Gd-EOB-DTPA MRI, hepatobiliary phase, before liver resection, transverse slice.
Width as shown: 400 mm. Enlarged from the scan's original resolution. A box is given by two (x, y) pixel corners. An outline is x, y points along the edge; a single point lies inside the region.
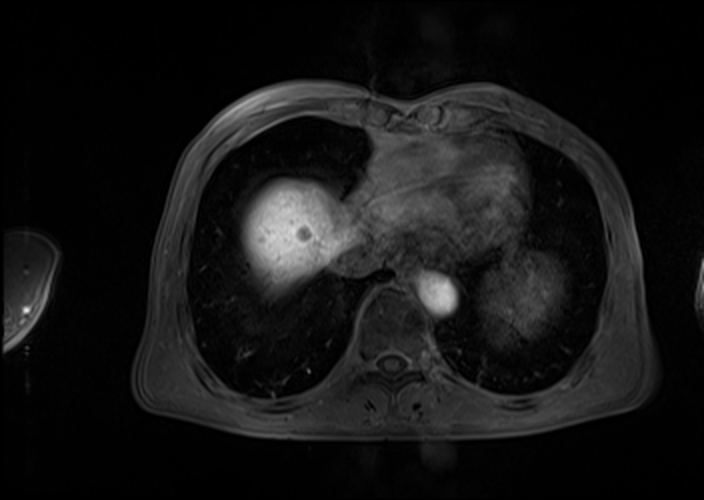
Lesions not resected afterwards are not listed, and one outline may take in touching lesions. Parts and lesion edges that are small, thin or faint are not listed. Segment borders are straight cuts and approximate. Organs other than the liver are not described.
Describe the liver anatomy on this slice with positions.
Segment 4 is seen at outline (288, 184) (313, 186) (322, 194) (325, 194) (327, 199) (335, 208) (335, 215) (337, 216) (337, 221) (339, 222) (339, 229) (331, 221) (328, 221) (315, 207) (312, 207) (299, 193) (296, 193). Segment 8 lies at outline (284, 184) (331, 222) (343, 243) (339, 251) (319, 267) (285, 281) (272, 281) (260, 273) (252, 259) (248, 224) (256, 206) (274, 188).
No lesion that was later resected is cut by this slice.